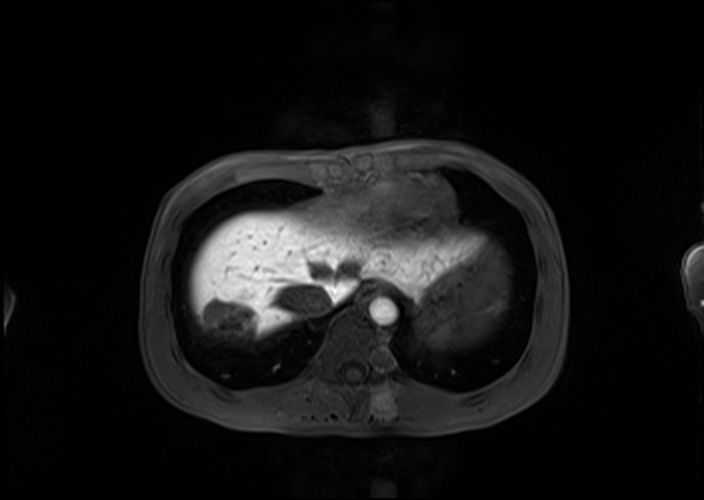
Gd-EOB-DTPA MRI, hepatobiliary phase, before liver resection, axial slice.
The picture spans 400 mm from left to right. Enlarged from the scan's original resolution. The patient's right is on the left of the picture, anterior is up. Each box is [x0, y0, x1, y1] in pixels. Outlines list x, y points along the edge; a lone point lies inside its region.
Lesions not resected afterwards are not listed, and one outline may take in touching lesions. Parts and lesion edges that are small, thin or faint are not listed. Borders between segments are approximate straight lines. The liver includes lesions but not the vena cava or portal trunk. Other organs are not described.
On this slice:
- Liver: outline 256,212 301,212 354,238 439,236 454,230 473,230 485,237 455,271 434,279 419,297 383,277 350,277 357,287 332,307 330,294 321,285 290,285 279,301 293,312 291,317 249,343 222,343 204,329 202,316 192,305 192,300 202,299 192,293 194,264 218,228
- Focal liver lesion: [202, 298, 257, 343]; in segment VII; 34 mm across on this slice; hypointense relative to the liver